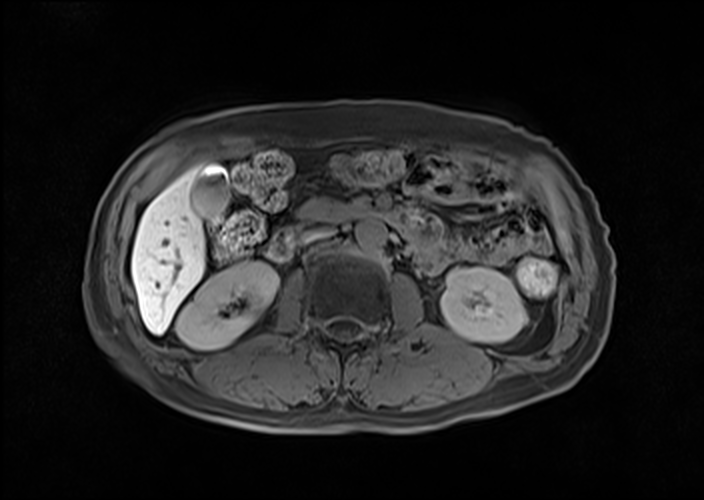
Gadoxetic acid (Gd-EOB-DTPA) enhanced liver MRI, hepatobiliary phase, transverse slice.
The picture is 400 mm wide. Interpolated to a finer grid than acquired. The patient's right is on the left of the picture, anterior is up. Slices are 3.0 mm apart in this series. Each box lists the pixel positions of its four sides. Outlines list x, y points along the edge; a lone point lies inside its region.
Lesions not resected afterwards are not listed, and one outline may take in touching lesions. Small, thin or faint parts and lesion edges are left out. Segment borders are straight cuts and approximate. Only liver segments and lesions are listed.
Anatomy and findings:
- Segment V (right anterior section, inferior): left=132, top=164, right=205, bottom=285
- Segment VI (right posterior section, inferior): outline (200, 268) (205, 268) (203, 277) (187, 292) (179, 307) (175, 308) (165, 331) (161, 335) (154, 335) (142, 319) (136, 286)